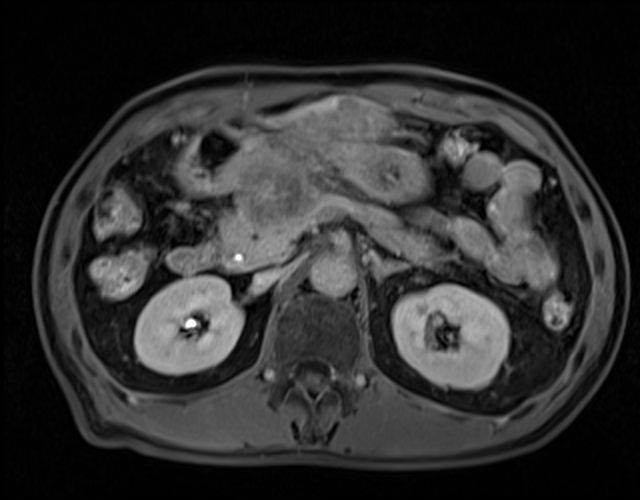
Hepatobiliary-phase MRI of the liver with Gd-EOB-DTPA, axial image.
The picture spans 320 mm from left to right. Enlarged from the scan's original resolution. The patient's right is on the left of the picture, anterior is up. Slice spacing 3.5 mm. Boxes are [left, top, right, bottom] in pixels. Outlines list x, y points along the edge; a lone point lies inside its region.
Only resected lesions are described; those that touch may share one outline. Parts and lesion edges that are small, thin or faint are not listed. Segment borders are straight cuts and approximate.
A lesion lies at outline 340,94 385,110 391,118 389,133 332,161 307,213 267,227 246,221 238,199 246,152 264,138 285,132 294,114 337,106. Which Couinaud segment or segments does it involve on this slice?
S3.
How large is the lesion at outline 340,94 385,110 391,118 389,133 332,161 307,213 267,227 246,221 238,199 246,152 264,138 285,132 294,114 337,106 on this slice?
About 89 mm.
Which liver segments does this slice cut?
S3.
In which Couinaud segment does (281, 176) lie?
S3.
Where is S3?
Outline 340,94 385,108 395,127 332,161 323,174 321,191 315,194 315,205 305,215 269,227 246,221 236,199 242,160 264,138 286,131 268,120.